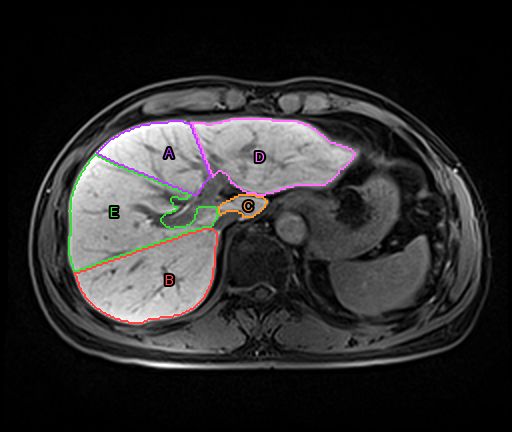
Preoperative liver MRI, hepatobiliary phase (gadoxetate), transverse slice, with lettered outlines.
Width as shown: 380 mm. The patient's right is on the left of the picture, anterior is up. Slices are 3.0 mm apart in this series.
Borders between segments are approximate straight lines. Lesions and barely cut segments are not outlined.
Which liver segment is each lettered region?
A: Couinaud segment IV
B: Couinaud segment VII
C: Couinaud segment I
D: Couinaud segment II
E: Couinaud segment VIII